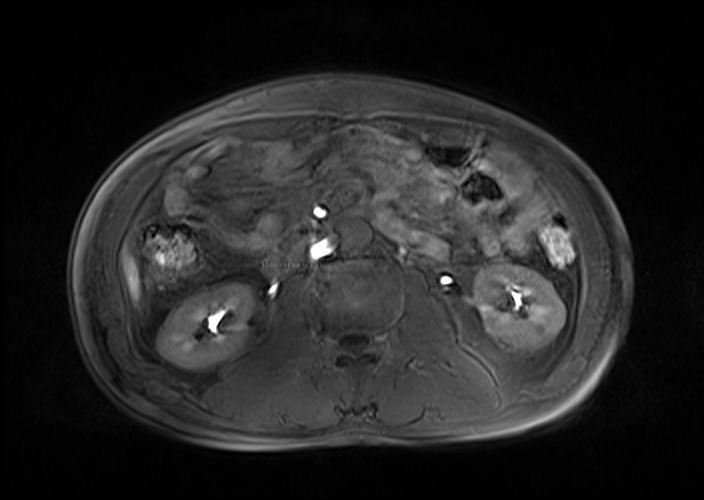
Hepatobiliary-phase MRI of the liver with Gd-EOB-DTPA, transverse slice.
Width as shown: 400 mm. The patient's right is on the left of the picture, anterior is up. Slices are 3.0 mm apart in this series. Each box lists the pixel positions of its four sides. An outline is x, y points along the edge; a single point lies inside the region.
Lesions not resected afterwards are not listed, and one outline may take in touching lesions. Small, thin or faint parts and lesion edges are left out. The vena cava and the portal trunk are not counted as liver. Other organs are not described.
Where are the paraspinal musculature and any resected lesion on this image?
The right paraspinal musculature lies at (319, 402). The left paraspinal musculature lies at (399, 398).
No lesion that was later resected is cut by this slice.